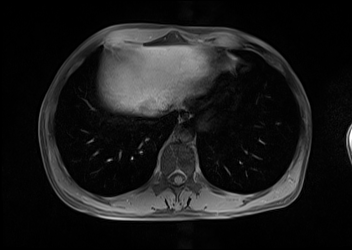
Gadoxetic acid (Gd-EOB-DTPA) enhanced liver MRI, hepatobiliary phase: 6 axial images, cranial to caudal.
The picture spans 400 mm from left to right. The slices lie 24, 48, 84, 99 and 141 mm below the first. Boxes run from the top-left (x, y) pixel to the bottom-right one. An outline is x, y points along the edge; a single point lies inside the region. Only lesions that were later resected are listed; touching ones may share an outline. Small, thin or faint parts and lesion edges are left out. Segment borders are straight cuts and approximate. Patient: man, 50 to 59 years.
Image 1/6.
Cuts Couinaud segments II, IV and VIII.
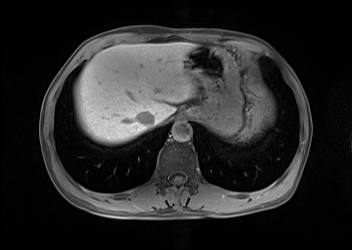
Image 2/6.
Cuts Couinaud segments I, II, IV, VII and VIII.
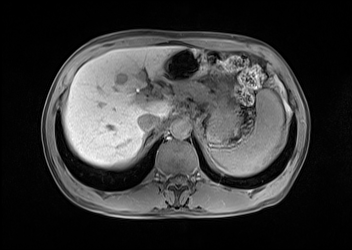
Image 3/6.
Cuts Couinaud segments I, III, IV, VII and VIII. Hepatic lesion at (114, 73) to (128, 85), in Couinaud segment IV, measuring 18 mm on this slice, darker than the surrounding parenchyma.
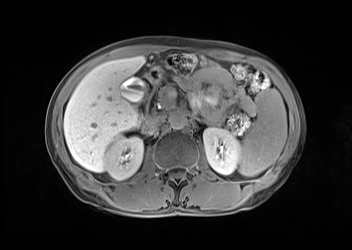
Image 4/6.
Cuts Couinaud segments IV, V and VI.
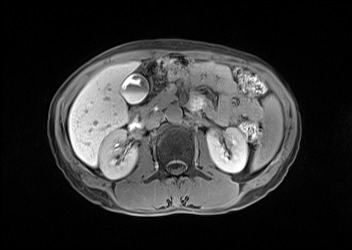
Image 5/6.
Cuts Couinaud segments IV, V and VI.
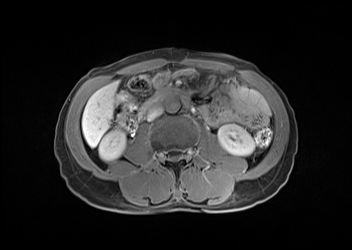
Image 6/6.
Cuts the liver.
Impression: hepatic lesion in Couinaud segment IV, up to 18 mm across; later resected. Pathology after resection: hepatocellular carcinoma.